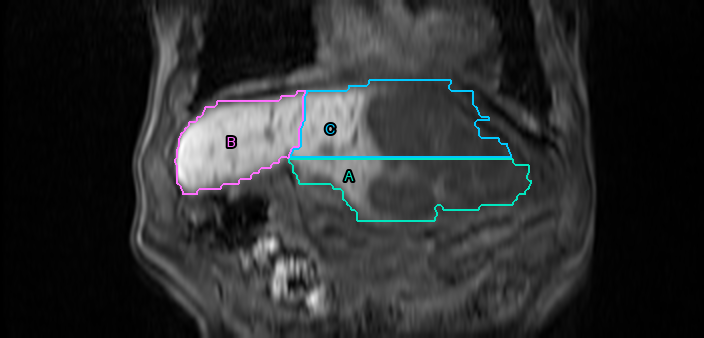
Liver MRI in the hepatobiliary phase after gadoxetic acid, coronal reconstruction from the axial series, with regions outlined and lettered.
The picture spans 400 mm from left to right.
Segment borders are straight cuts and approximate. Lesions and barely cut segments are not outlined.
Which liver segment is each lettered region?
A: segment 3
B: segment 4
C: segment 2